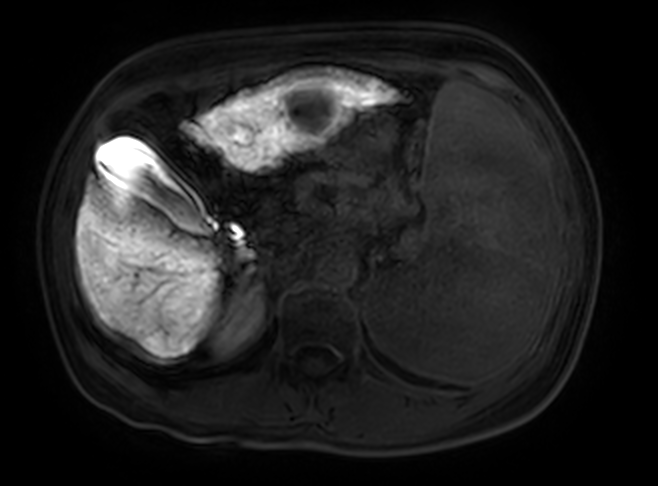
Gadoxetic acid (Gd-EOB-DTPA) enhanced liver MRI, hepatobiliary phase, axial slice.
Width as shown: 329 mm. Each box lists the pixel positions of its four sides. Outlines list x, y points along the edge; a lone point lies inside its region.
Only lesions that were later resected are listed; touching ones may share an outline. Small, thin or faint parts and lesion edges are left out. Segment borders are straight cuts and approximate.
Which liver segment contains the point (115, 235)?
Segment 5.
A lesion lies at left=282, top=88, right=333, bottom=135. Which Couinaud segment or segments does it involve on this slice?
Segment 3.
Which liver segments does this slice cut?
Segments 3, 4, 5 and 6.